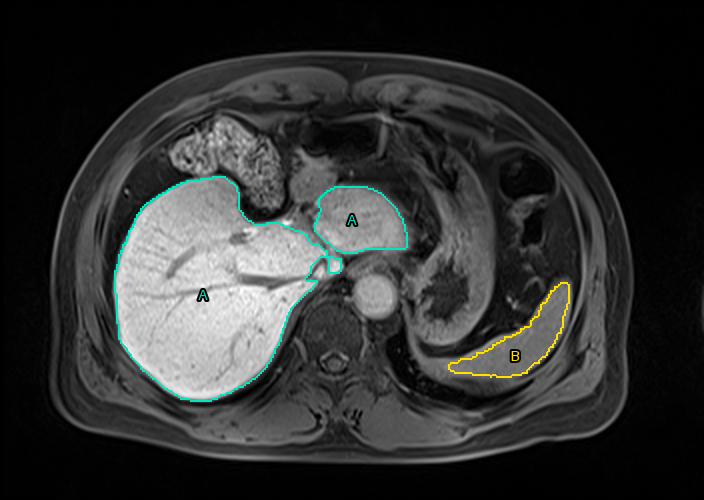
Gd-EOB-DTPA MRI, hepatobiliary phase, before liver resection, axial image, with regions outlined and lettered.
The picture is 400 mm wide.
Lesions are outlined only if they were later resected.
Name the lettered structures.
A: liver
B: spleen